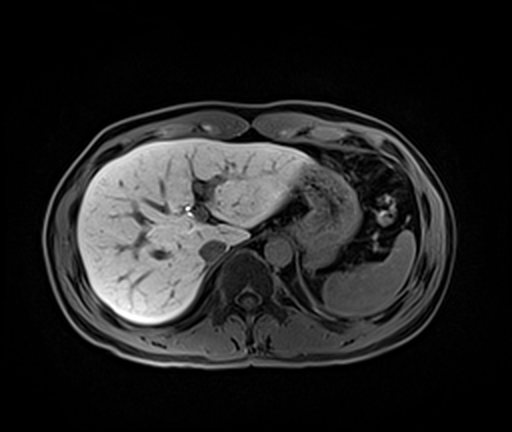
Liver MRI in the hepatobiliary phase after gadoxetic acid, transverse slice.
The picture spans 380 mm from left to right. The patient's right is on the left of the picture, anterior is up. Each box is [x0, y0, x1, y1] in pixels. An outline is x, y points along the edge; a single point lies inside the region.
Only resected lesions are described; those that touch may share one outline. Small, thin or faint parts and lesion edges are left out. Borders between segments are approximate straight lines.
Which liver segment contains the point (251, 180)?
Segment III (left lateral section, inferior).
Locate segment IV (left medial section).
Outline 186,138 199,140 203,179 194,177 191,180 193,201 187,208 191,217 201,224 199,231 190,227 147,183 118,161 118,158 142,144.
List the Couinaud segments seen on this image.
Segments I, III, IV, VII and VIII.
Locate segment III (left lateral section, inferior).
Outline 200,140 215,140 228,144 277,144 299,150 313,158 315,163 306,163 297,172 283,199 269,215 251,227 240,227 222,221 206,209 206,204 214,199 216,182 213,179 204,179.